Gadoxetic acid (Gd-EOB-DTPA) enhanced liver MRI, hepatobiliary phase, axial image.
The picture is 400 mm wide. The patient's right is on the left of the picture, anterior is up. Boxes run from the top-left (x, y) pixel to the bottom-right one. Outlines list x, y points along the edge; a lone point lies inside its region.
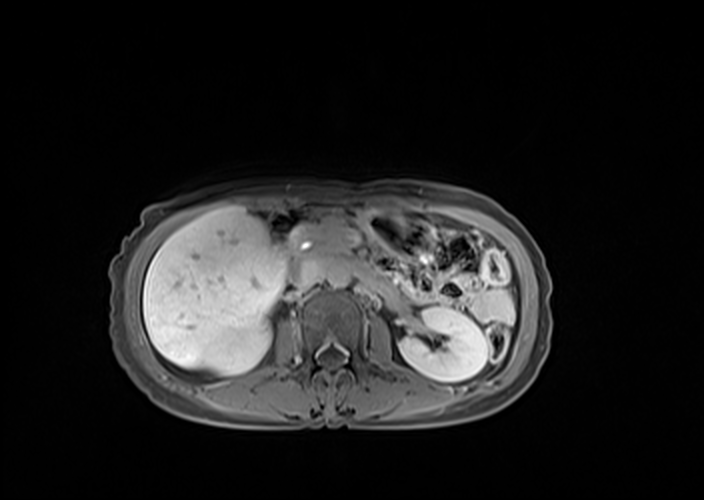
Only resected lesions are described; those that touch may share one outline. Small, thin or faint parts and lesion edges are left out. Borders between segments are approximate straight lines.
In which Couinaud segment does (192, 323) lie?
Segment VI.
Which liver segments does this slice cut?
Segments V and VI.
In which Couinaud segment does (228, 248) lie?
Segment V.
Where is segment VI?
Outline 150,264 275,305 259,321 238,329 227,351 215,363 180,367 170,363 154,347 146,327 144,276.